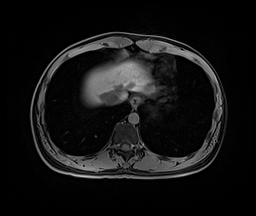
Hepatobiliary-phase MRI of the liver with Gd-EOB-DTPA: 8 axial slices through the liver, ordered from head to feet.
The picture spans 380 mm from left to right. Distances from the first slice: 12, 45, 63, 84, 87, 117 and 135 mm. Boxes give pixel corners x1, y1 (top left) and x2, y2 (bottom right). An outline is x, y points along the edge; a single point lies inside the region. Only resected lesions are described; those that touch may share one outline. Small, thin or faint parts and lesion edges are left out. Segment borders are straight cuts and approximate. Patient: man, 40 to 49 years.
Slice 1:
Shows segments 1, 2, 4, 7 and 8.
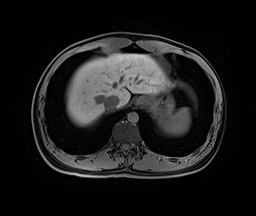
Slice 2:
Shows segments 1, 2, 4, 7 and 8.
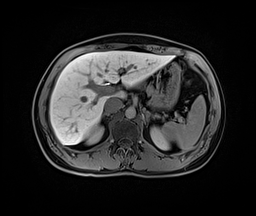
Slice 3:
Shows segments 1, 3, 4, 5 and 6.
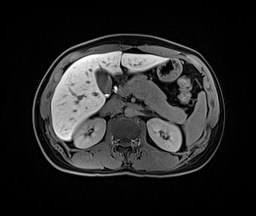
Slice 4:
Shows segments 3, 4, 5 and 6.
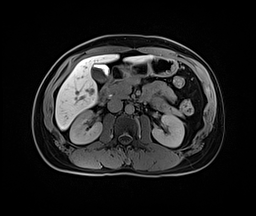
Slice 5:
Shows segments 3, 4, 5 and 6. Focal liver lesion at x1=89 y1=88 x2=94 y2=94, located in segment 5, 11 mm across on this slice, hypointense to the surrounding liver.
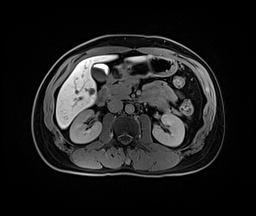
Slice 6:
Shows segments 3, 4, 5 and 6. Focal liver lesion at x1=88 y1=88 x2=94 y2=95, in segment 5, longest diameter 13 mm here, hypointense relative to the liver.
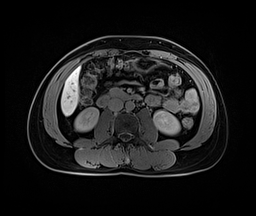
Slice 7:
Shows the liver.
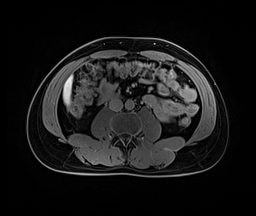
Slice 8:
Shows the liver.
Impression: focal liver lesion in segment 5, up to 13 mm across; later resected. Pathology after resection: hepatocellular carcinoma. Pathology of the surrounding liver: fibrosis or cirrhosis.